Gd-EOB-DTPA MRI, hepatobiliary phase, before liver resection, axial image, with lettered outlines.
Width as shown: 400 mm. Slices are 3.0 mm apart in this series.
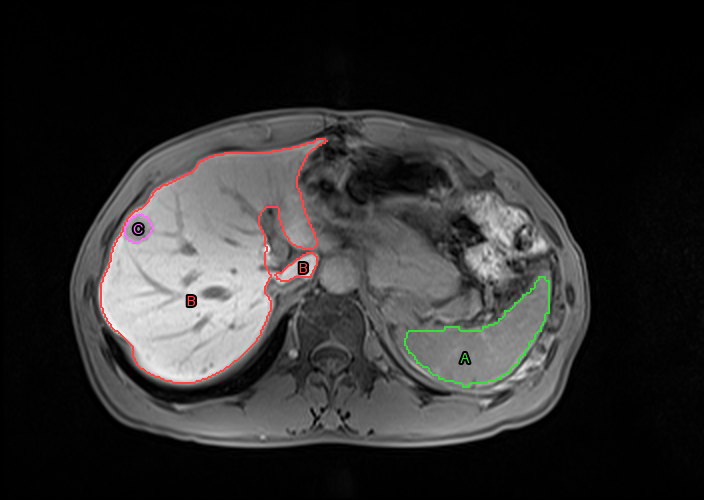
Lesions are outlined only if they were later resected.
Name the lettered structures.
A: spleen
B: liver
C: focal liver lesion (later resected)